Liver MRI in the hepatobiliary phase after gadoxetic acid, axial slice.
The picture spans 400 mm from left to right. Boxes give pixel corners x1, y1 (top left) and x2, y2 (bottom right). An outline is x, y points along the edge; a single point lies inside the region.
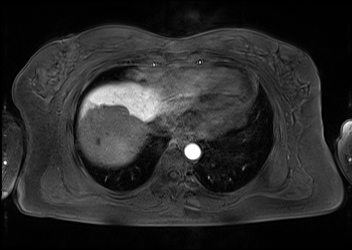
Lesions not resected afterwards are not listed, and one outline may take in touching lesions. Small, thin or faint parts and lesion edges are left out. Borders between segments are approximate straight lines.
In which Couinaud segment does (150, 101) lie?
Segment IV.
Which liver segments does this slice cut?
Segments IV, VII and VIII.
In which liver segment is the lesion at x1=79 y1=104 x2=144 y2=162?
Segment VII, extending into segment VIII.
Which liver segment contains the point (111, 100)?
Segment VIII.
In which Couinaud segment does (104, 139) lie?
Segment VII.